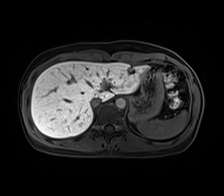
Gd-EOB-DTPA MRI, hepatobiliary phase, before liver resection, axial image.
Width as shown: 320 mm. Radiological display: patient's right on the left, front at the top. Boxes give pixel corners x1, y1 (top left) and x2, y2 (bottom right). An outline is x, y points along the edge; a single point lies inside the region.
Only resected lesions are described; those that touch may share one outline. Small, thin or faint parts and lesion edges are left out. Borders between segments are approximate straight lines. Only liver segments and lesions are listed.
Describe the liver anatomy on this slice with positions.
Segment I is seen at (104, 95). Segment II lies at (124, 79). Segment IV is seen at (96, 73). Segment VII: (56, 118). Segment VIII is seen at (63, 81).